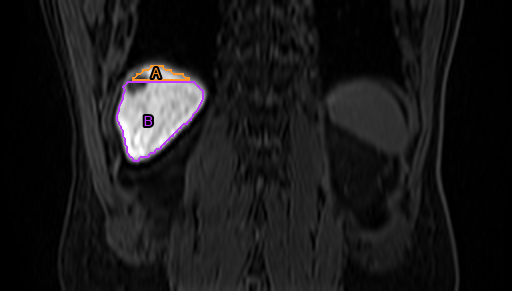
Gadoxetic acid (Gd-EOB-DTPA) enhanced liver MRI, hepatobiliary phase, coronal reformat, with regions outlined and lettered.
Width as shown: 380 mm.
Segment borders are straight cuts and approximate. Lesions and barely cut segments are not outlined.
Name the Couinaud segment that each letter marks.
A: S7
B: S6